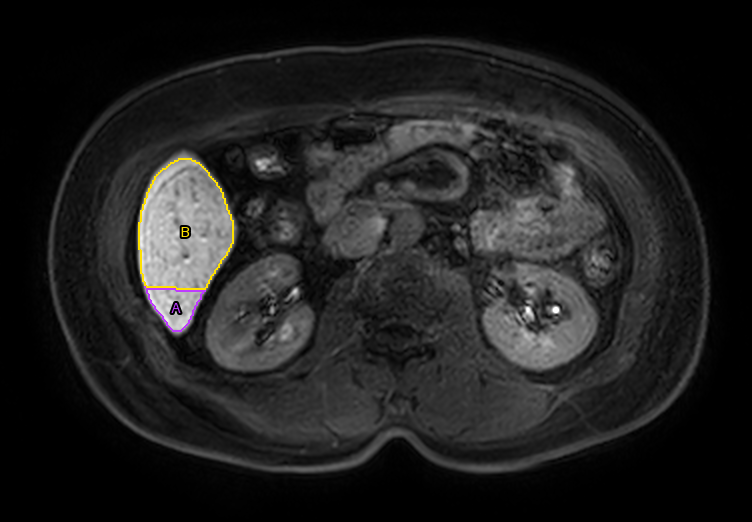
Gadoxetic acid (Gd-EOB-DTPA) enhanced liver MRI, hepatobiliary phase, axial slice, with lettered outlines.
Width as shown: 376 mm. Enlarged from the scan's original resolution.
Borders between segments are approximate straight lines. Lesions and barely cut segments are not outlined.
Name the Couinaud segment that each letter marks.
A: segment 6
B: segment 5